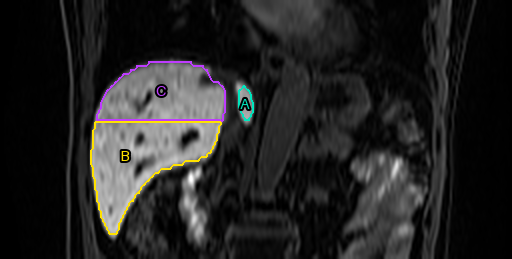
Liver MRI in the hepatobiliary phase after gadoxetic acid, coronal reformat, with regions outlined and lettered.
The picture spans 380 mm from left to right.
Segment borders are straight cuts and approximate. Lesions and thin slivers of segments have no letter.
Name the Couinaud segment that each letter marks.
A: segment I
B: segment V
C: segment VIII